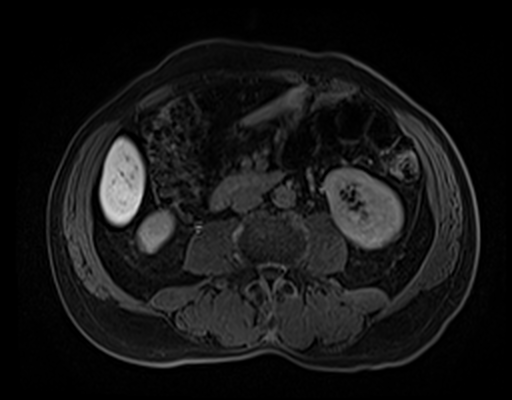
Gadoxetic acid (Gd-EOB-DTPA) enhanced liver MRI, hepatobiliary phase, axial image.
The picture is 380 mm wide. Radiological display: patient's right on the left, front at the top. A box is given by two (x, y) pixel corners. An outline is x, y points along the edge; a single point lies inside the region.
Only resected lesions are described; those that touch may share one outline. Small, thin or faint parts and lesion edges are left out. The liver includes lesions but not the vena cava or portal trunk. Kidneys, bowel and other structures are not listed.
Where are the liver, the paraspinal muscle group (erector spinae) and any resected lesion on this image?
The liver is seen at outline (116, 140) (125, 140) (135, 148) (143, 172) (139, 203) (133, 215) (123, 223) (116, 223) (106, 215) (100, 197) (106, 158). The right paraspinal muscle group (erector spinae) is seen at outline (220, 290) (233, 290) (242, 300) (249, 300) (253, 304) (253, 325) (259, 326) (259, 331) (251, 343) (224, 345) (209, 329) (205, 330) (205, 335) (194, 335) (176, 327) (176, 312) (180, 308) (194, 298) (213, 296). The left paraspinal muscle group (erector spinae) is seen at outline (288, 292) (301, 296) (302, 300) (312, 292) (331, 296) (340, 304) (361, 310) (363, 321) (355, 337) (348, 337) (339, 343) (322, 343) (320, 337) (315, 345) (305, 347) (294, 347) (282, 341) (278, 331) (278, 308) (284, 294).
No resected lesion lies on this slice.